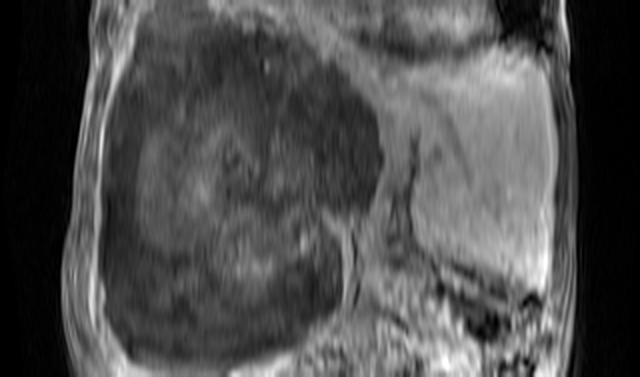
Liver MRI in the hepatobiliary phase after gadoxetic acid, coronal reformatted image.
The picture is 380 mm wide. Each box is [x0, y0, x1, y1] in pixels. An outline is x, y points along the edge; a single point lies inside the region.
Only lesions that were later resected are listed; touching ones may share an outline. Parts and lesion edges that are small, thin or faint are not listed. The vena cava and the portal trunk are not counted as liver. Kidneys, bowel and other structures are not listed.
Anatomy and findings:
- Liver: [88, 0, 561, 376]
- Focal liver lesion: [92, 0, 409, 376]; longest diameter 244 mm here; hypointense to the surrounding liver